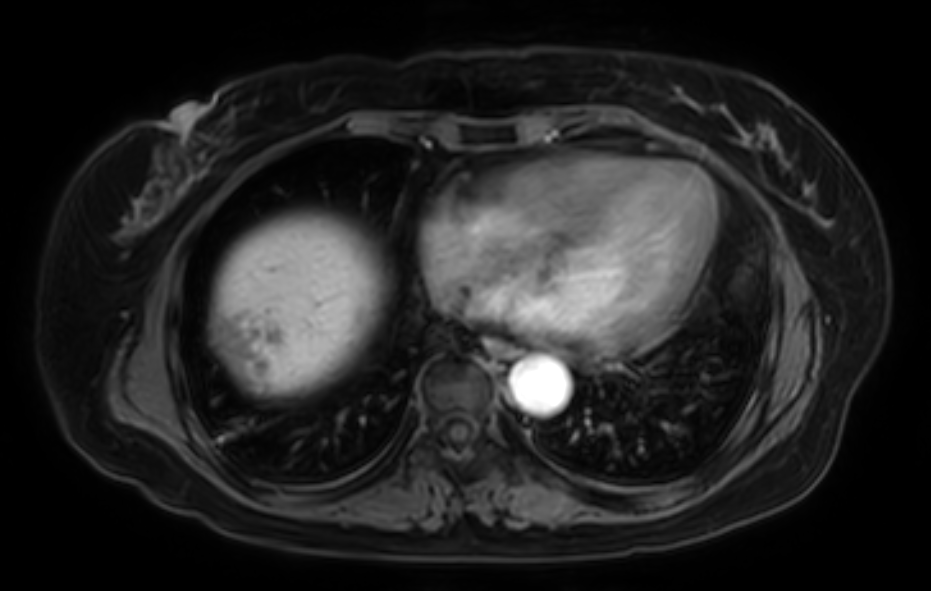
Gd-EOB-DTPA MRI, hepatobiliary phase, before liver resection: 9 axial images, cranial to caudal.
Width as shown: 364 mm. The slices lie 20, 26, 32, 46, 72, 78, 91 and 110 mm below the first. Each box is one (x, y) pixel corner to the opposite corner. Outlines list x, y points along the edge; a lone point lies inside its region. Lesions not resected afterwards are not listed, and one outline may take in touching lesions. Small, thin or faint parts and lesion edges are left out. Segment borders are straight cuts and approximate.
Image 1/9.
Seen here: Couinaud segments IV, VII and VIII. Focal liver lesion 1 at (208, 311) to (287, 396), located in Couinaud segment VIII with extension into Couinaud segment VII, measuring 36 mm on this slice.
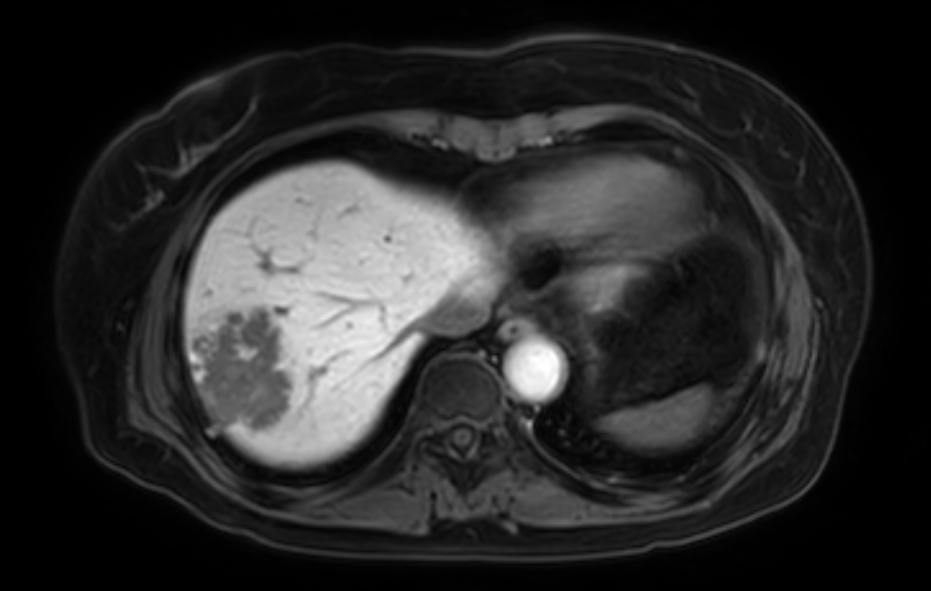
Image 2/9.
Seen here: Couinaud segments II, IV, VII and VIII. Focal liver lesion 1 at (191, 305) to (294, 436), in Couinaud segments VII and VIII, 52 mm across on this slice, darker than the surrounding parenchyma.
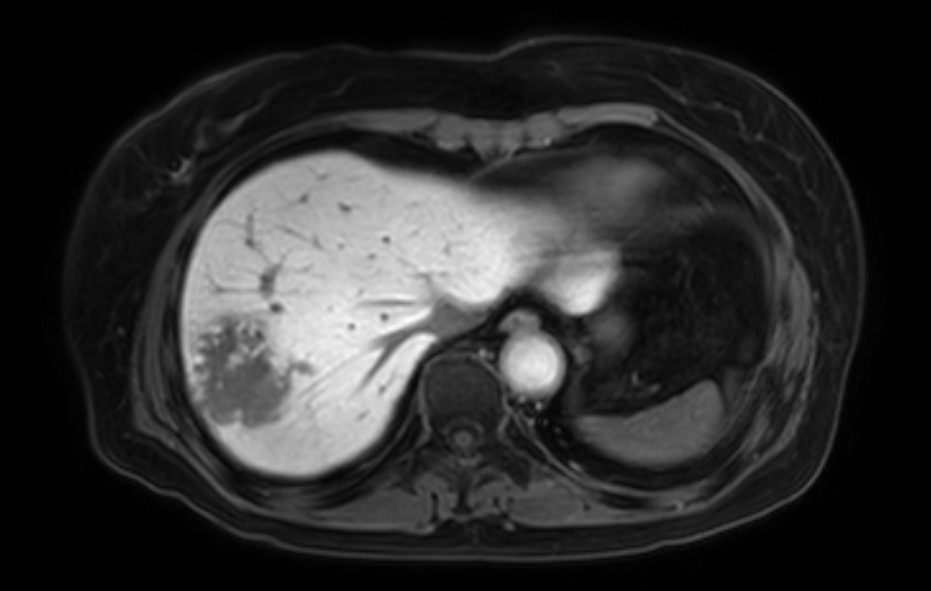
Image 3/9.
Seen here: Couinaud segments II, IV, VII and VIII. Focal liver lesion 1 at (194, 315) to (287, 427), lying in Couinaud segments VII and VIII, measuring 49 mm on this slice, hypointense relative to the liver.
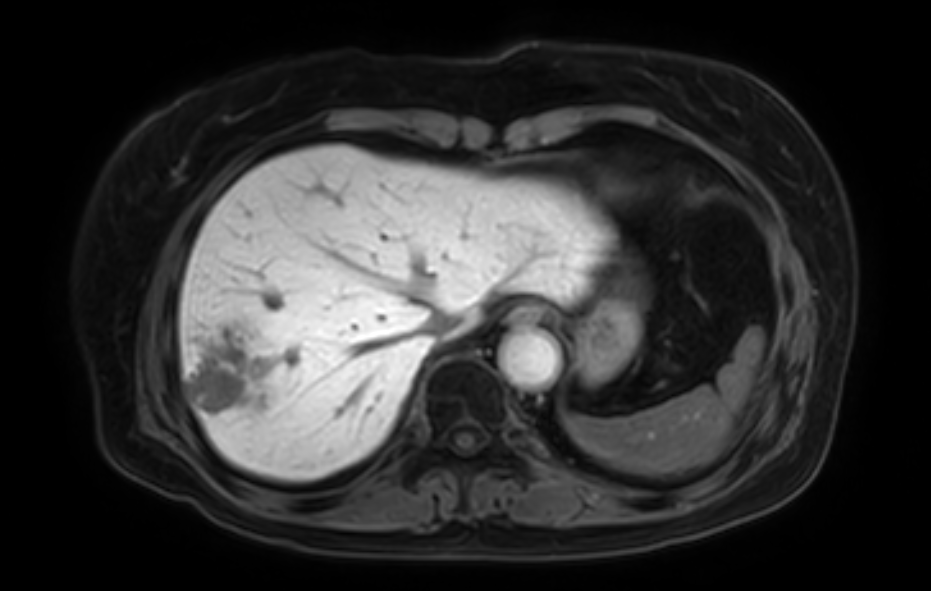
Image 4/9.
Seen here: Couinaud segments I, II, IV, VII and VIII. Focal liver lesion 1 at (185, 321) to (277, 413), located in Couinaud segments VII and VIII, 41 mm across on this slice.
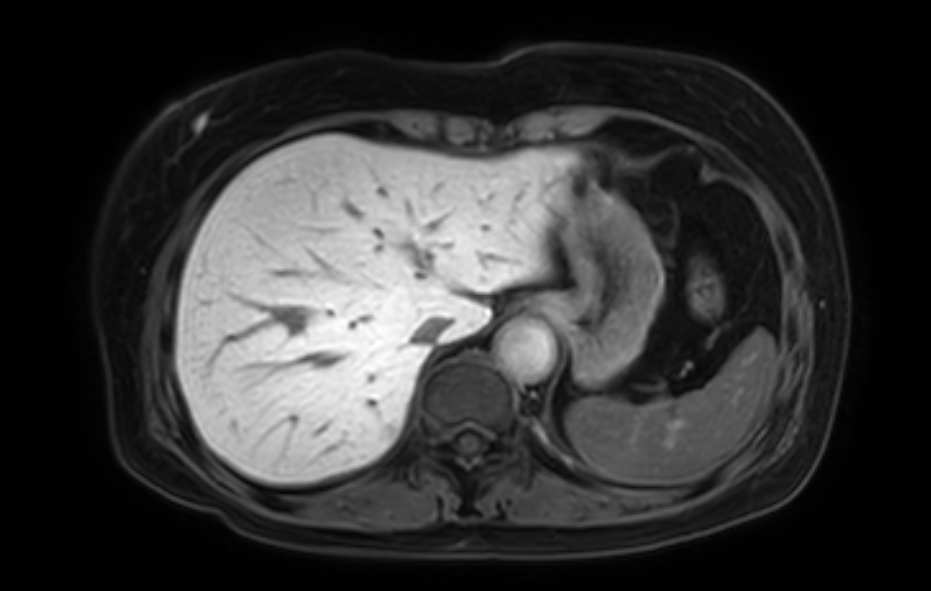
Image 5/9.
Seen here: Couinaud segments I, II, IV, VII and VIII.
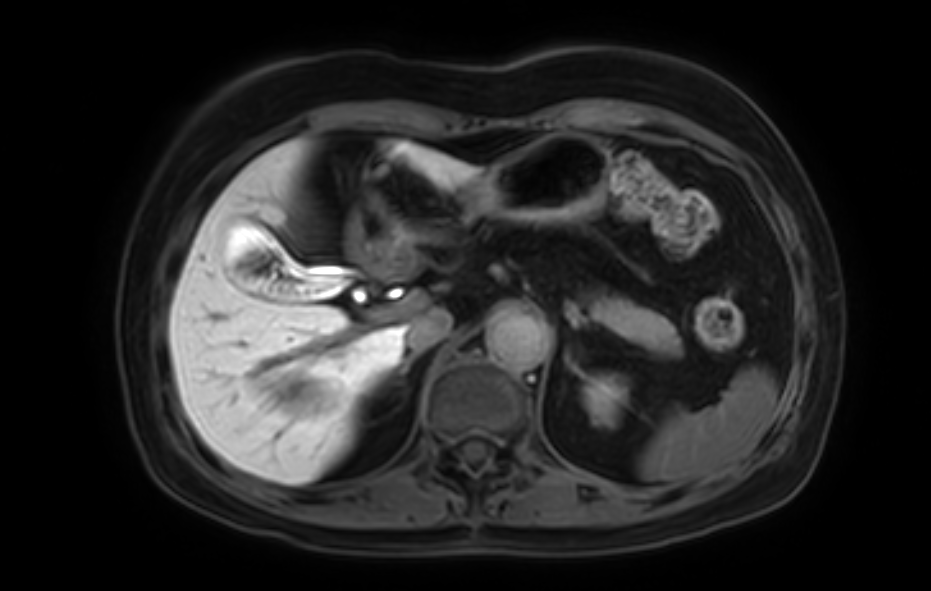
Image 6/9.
Seen here: Couinaud segments III, IV, V and VI. Focal liver lesion 2 at (243, 369) to (344, 422), lying in Couinaud segment VI, 41 mm across on this slice.
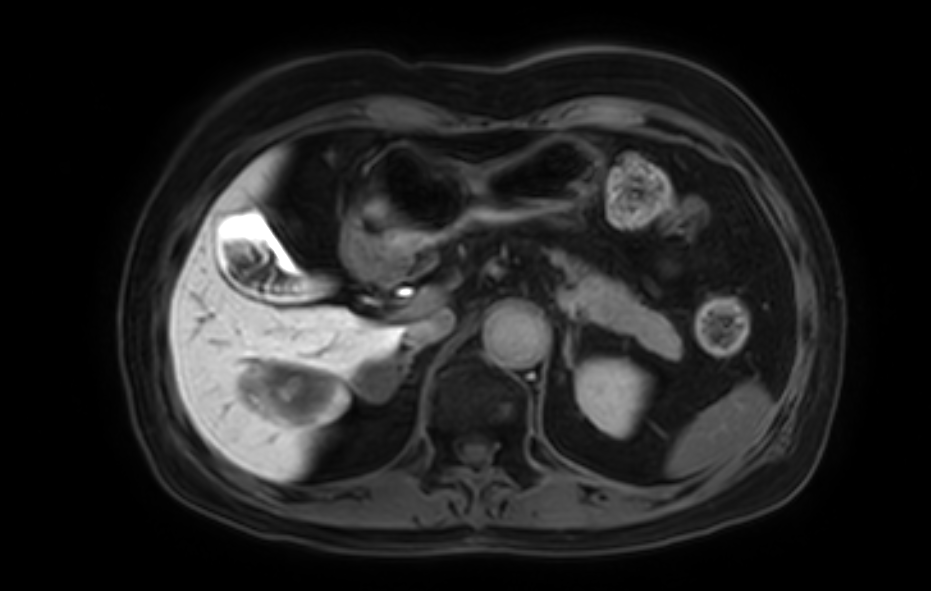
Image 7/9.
Seen here: Couinaud segments IV, V and VI. Focal liver lesion 2 at (237, 355) to (350, 427), in Couinaud segment VI, longest diameter 46 mm here, hypointense relative to the liver.
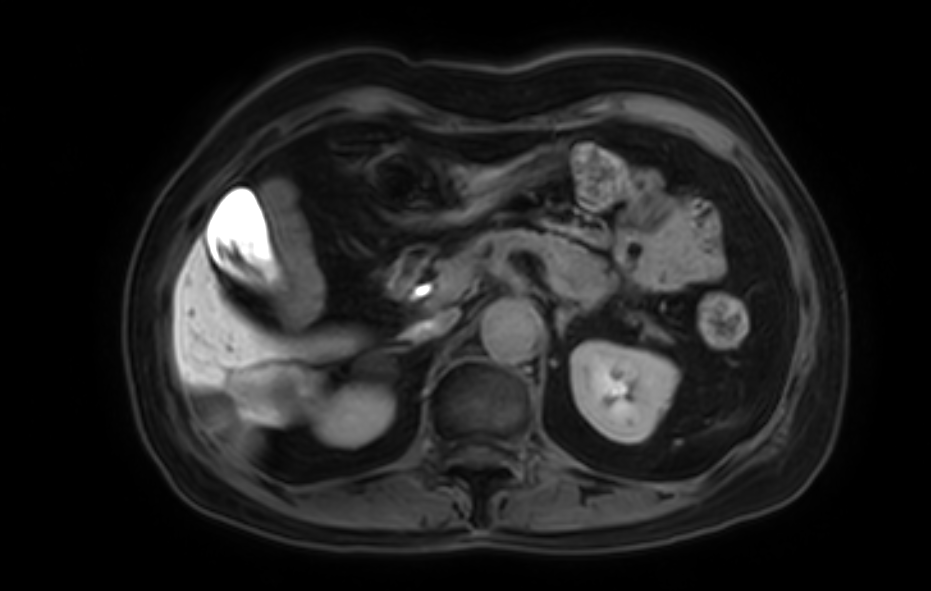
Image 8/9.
Seen here: Couinaud segments V and VI. Focal liver lesion 2 at (225, 364) to (321, 423), lying in Couinaud segment VI, measuring 38 mm on this slice.
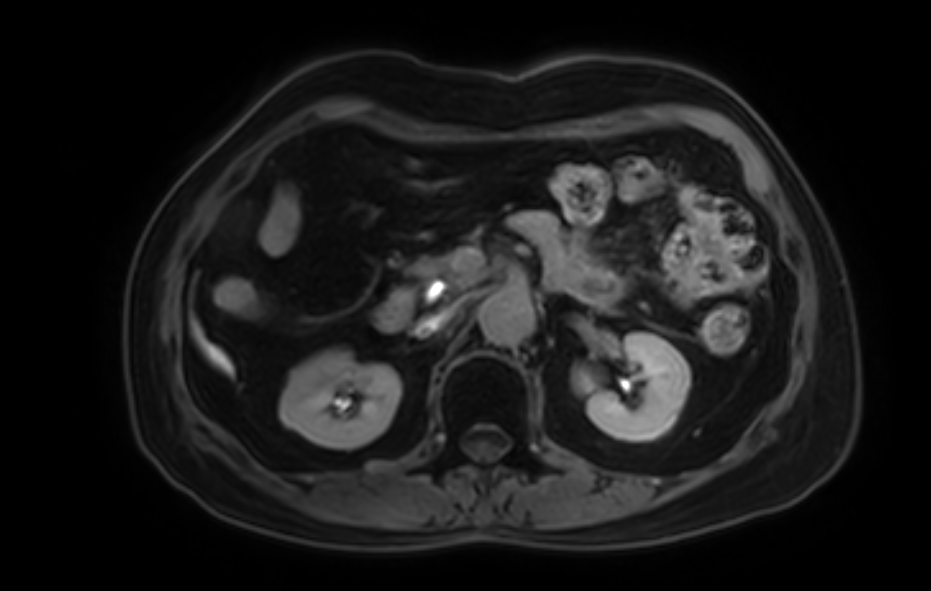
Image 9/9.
Seen here: the liver.
Summary: focal liver lesion 1 in Couinaud segments VII and VIII, up to 52 mm across; focal liver lesion 2, up to 47 mm across; later resected. Pathology after resection: hepatic metastasis.